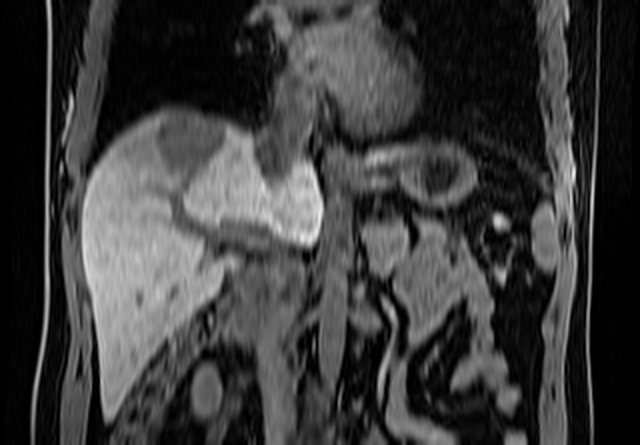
Gd-EOB-DTPA MRI, hepatobiliary phase, before liver resection, coronal reformatted image.
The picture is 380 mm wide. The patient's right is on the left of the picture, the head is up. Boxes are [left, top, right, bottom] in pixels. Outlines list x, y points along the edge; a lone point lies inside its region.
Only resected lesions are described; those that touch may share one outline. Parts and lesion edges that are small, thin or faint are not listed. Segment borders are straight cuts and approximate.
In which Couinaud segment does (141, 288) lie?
Segment V (right anterior section, inferior).
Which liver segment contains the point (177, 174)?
Segment VIII (right anterior section, superior).
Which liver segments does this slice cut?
Segments I, II, V and VIII.
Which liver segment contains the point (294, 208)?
Segment I (caudate lobe).
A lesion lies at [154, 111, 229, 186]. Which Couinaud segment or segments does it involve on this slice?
Segment VIII.
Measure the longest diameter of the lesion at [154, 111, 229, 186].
About 51 mm.
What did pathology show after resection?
Hepatocellular carcinoma.